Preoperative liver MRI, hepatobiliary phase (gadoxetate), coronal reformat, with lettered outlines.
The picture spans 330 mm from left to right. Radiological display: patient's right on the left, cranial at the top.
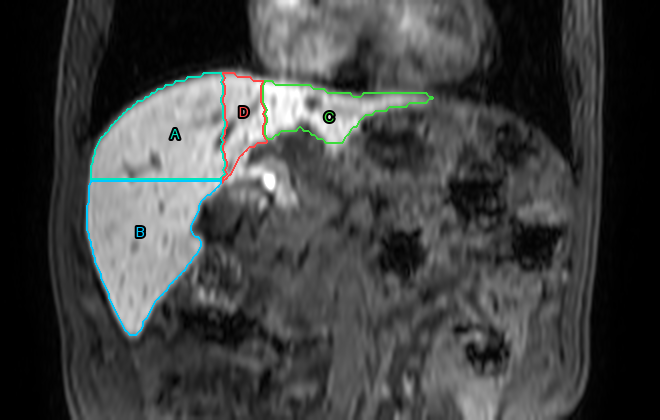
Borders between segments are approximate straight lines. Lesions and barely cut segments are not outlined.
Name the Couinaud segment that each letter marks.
A: segment VIII
B: segment V
C: segment II
D: segment IV